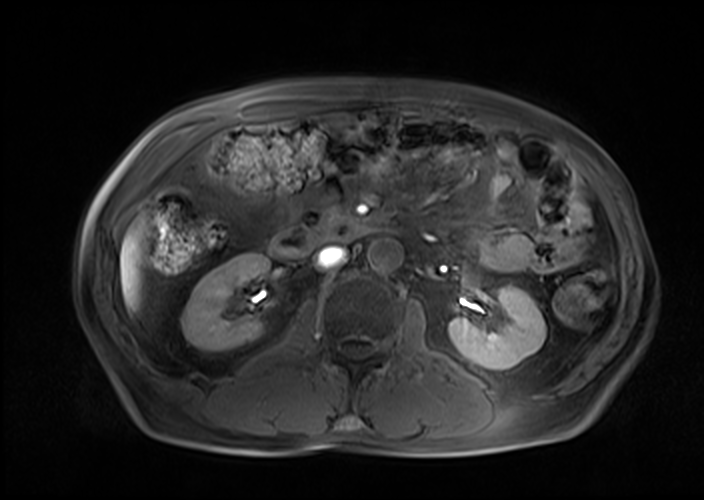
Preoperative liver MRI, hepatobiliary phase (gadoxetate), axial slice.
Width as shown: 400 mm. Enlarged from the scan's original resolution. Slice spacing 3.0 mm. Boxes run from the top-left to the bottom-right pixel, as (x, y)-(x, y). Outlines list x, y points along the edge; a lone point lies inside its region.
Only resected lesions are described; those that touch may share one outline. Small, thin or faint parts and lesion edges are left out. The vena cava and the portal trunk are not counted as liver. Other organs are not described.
{"liver": "(120, 228)-(137, 307)", "right paraspinal muscle group (erector spinae)": "(208, 368)-(341, 433)", "left paraspinal muscle group (erector spinae)": "(362, 372)-(493, 439)"}